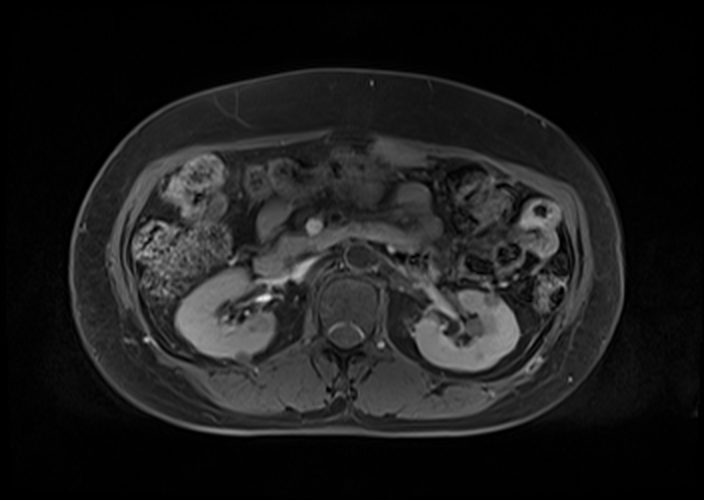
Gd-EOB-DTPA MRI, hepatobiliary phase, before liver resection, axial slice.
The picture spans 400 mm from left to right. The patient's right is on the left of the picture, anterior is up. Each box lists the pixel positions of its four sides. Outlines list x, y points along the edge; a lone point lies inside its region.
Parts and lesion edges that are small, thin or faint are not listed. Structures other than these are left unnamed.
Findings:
- Right paraspinal muscle group: left=210, top=356, right=335, bottom=409
- Left paraspinal muscle group: left=350, top=362, right=485, bottom=415